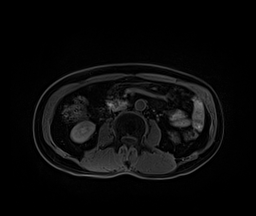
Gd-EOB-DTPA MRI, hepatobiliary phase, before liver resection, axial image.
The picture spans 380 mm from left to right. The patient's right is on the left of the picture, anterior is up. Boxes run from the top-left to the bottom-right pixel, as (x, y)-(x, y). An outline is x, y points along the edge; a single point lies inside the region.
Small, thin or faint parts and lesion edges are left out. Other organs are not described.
The right paraspinal musculature lies at outline (105, 148) (113, 148) (115, 153) (122, 153) (125, 157) (125, 160) (123, 161) (123, 166) (121, 166) (117, 169) (113, 169) (111, 171) (95, 171) (89, 170) (81, 163) (81, 160) (87, 155) (100, 150) (103, 150). The left paraspinal musculature occupies outline (143, 151) (147, 151) (150, 153) (156, 152) (166, 157) (171, 158) (175, 162) (174, 168) (163, 173) (143, 173) (139, 171) (130, 164) (131, 154) (136, 152) (137, 155).